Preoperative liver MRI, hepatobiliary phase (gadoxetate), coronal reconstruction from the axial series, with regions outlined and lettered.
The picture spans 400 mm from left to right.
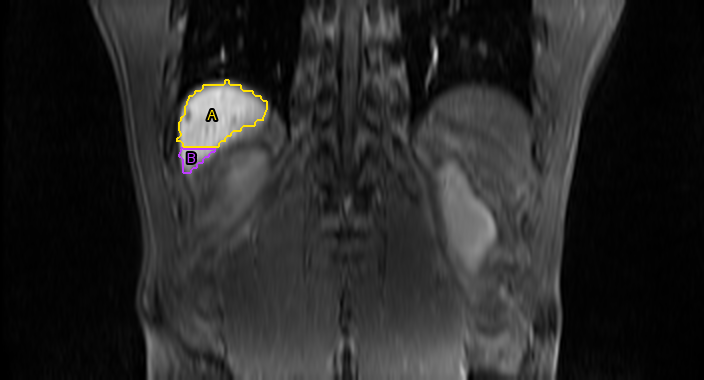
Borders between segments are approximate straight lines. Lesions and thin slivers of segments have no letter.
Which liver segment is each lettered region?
A: segment VII
B: segment VI